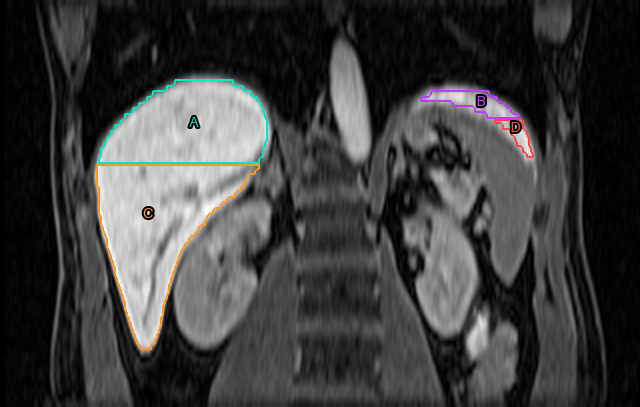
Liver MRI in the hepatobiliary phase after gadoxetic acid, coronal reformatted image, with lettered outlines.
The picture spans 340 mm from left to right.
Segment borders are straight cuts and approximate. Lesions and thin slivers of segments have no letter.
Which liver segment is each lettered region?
A: Couinaud segment VII
B: Couinaud segment II
C: Couinaud segment VI
D: Couinaud segment III